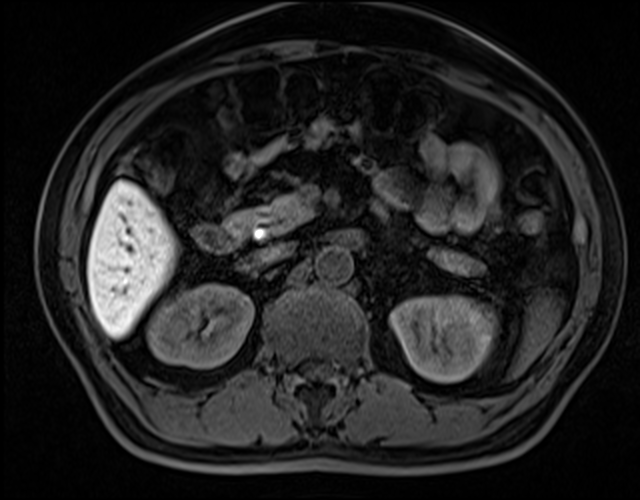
Gd-EOB-DTPA MRI, hepatobiliary phase, before liver resection, axial image.
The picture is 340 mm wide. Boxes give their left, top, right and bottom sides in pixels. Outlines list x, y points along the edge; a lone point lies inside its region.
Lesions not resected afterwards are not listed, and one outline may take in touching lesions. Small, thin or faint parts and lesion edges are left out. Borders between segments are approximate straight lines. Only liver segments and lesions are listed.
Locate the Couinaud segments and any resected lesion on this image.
Couinaud segment V: outline (118, 180) (131, 180) (141, 188) (171, 226) (179, 248) (179, 257) (173, 263) (88, 263) (90, 238) (100, 206). Couinaud segment VI: outline (88, 264) (175, 264) (175, 267) (169, 283) (141, 321) (123, 339) (114, 339) (94, 315) (88, 293).
This slice passes through no resected lesion.